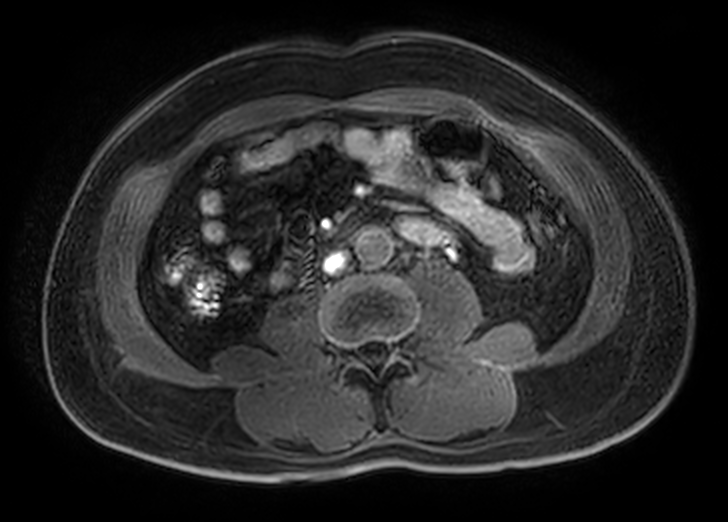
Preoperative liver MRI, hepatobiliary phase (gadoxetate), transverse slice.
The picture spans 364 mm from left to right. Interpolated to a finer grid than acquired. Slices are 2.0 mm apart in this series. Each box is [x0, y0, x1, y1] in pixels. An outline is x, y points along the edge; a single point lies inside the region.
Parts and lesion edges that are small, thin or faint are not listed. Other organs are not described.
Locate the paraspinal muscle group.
The right paraspinal muscle group is seen at [236, 382, 375, 451]. The left paraspinal muscle group is seen at [394, 368, 515, 441].